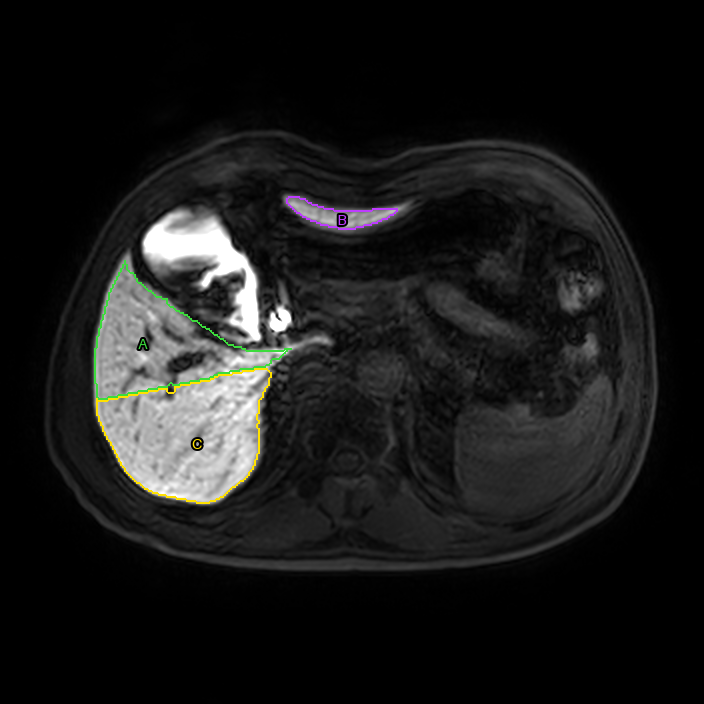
Preoperative liver MRI, hepatobiliary phase (gadoxetate), transverse slice, with lettered outlines.
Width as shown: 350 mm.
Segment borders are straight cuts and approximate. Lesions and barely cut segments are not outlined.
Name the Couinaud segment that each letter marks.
A: segment V (right anterior section, inferior)
B: segment III (left lateral section, inferior)
C: segment VI (right posterior section, inferior)